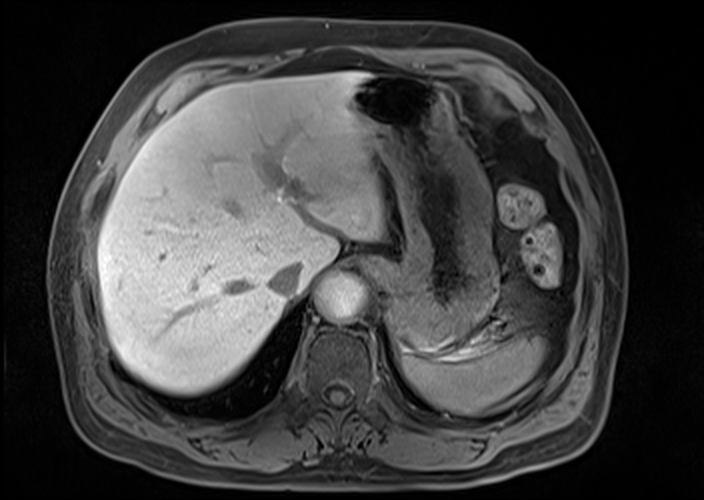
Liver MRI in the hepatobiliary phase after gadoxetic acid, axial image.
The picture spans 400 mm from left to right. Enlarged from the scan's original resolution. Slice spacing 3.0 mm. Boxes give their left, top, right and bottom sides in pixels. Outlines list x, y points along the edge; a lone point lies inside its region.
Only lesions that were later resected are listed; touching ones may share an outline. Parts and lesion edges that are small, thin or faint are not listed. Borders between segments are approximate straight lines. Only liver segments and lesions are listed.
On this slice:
- Segment I: (312, 248)
- Segment II: (323, 141)
- Segment IV: (226, 135)
- Segment VII: (188, 347)
- Segment VIII: (169, 237)